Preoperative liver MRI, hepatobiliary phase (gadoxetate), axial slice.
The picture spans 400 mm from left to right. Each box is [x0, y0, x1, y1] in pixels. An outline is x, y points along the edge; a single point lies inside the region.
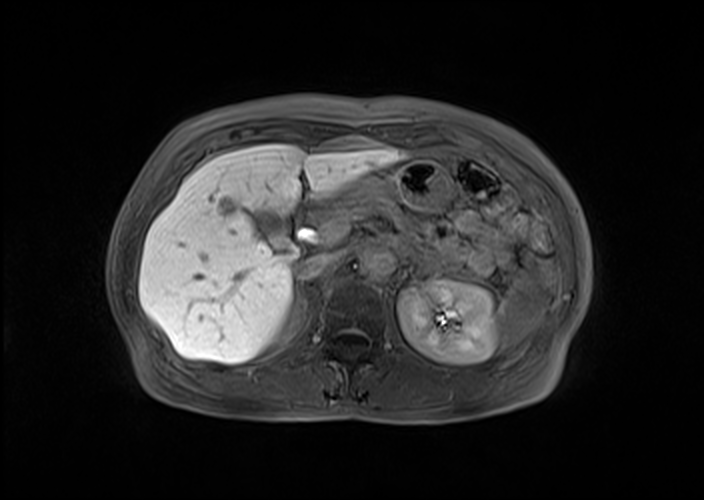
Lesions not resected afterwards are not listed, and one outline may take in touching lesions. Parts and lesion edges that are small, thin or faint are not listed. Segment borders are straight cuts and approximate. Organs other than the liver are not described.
Segment 3: (325, 174). Segment 4: (265, 178). Segment 5: (204, 230). Segment 6 lies at (227, 318). Hepatic lesion: [216, 194, 237, 215], located in segment 5, longest diameter 13 mm here, darker than the surrounding parenchyma.